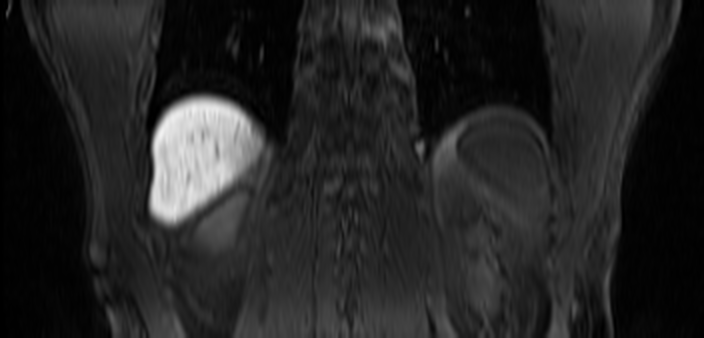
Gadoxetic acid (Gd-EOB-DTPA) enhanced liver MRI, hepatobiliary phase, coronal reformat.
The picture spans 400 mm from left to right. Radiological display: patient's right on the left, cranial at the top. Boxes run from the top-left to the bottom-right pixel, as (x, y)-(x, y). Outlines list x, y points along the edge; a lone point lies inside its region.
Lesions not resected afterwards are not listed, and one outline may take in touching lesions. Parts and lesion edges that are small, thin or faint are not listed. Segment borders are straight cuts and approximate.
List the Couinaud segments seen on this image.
Couinaud segments VI and VII.
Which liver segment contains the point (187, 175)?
Couinaud segment VI.
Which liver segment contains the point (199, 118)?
Couinaud segment VII.